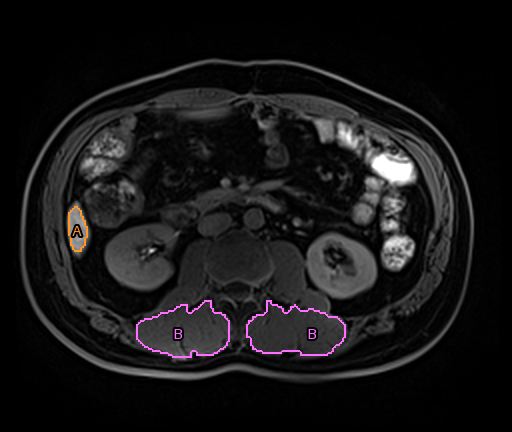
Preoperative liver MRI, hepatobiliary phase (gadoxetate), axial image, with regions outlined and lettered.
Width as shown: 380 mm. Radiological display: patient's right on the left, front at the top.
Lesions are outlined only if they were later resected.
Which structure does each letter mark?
A: liver
B: paraspinal musculature